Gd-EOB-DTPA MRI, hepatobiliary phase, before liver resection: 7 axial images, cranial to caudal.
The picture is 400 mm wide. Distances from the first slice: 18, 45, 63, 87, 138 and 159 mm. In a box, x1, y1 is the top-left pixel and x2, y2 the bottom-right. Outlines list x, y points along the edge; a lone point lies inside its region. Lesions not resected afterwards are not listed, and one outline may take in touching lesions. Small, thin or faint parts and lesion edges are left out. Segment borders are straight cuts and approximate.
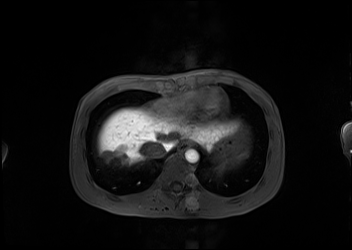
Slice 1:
Shows segments 1, 2, 4, 7 and 8. Liver lesion at x1=99 y1=143 x2=128 y2=168, in segment 7, 36 mm across on this slice, darker than the surrounding parenchyma.
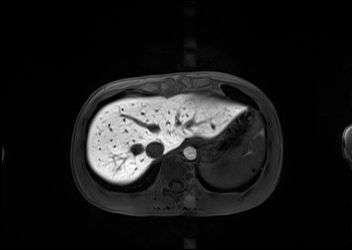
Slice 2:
Shows segments 1, 2, 4, 7 and 8.
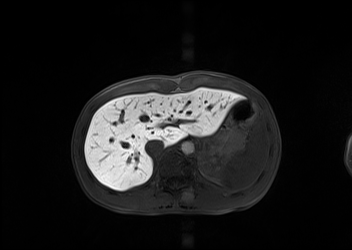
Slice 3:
Shows segments 1, 2, 4, 7 and 8.
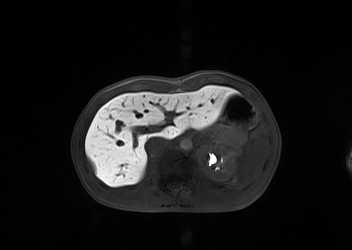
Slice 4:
Shows segments 1, 2, 4, 7 and 8.
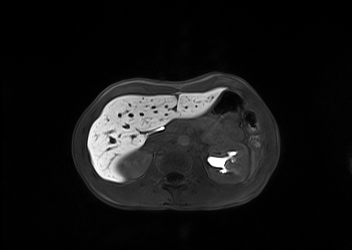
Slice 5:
Shows segments 3, 4, 5 and 6.
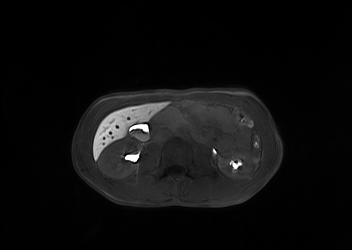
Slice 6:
Shows the liver.
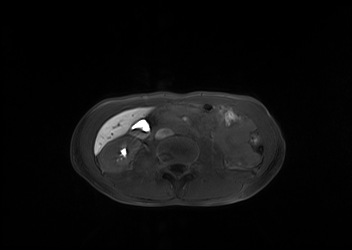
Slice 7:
Shows the liver.
Overall: liver lesion in segment 7, up to 36 mm across; later resected. Pathology after resection: teratoma.